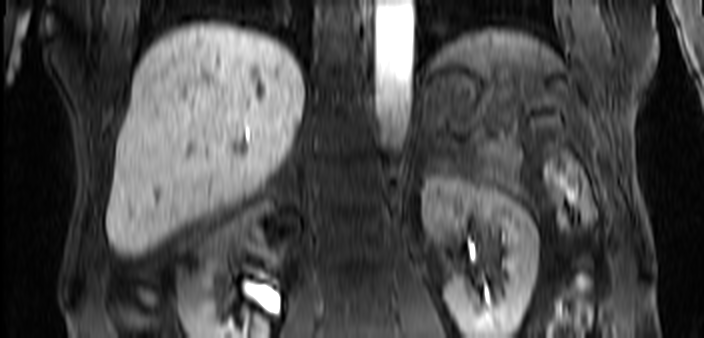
Hepatobiliary-phase MRI of the liver with Gd-EOB-DTPA, coronal reconstruction from the axial series.
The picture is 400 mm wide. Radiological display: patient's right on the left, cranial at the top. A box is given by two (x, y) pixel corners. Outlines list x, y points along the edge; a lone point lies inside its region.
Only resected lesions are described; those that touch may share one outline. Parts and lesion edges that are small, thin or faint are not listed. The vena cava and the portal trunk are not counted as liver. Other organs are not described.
Located structures:
- Liver: (106, 21)-(303, 252)